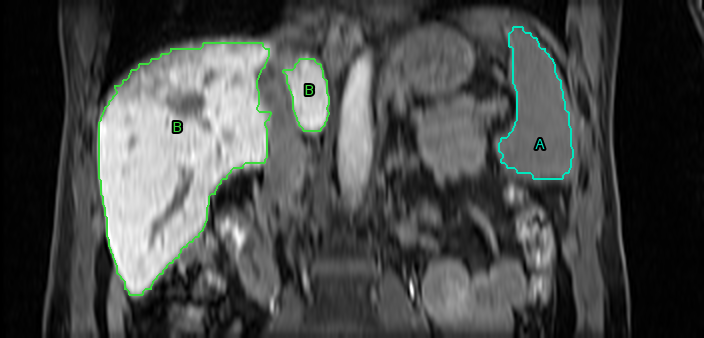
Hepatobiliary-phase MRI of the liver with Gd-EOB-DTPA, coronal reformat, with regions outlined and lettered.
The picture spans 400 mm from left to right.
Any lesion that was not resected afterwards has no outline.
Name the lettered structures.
A: spleen
B: liver